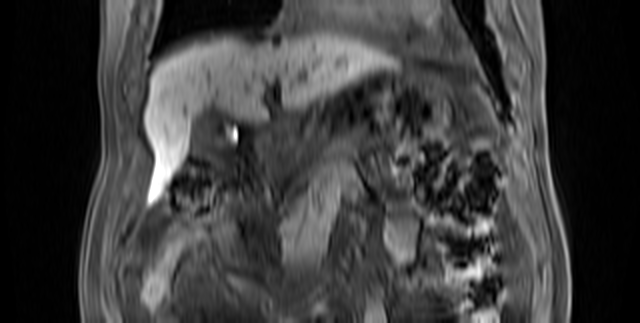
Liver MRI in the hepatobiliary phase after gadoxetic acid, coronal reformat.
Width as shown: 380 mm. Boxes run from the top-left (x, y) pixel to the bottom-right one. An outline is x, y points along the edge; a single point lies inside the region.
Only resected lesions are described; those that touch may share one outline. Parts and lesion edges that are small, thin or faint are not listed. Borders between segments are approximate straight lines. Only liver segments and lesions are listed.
{"Couinaud segment II": "outline 295,35 356,35 358,40 368,40 376,50 386,50 401,64 398,70 370,70 368,75 361,75 358,80 281,80 280,41 293,40", "Couinaud segment III": "outline 282,81 347,81 347,84 341,85 332,95 321,95 306,110 287,110 282,104", "Couinaud segment IV": "outline 221,35 246,45 279,41 279,79 261,97 266,120 239,120 216,105 207,105 190,120 174,100 166,79 168,56", "Couinaud segment V": "outline 149,101 176,101 189,117 189,145 183,160 171,172 169,180 161,188 161,195 154,201 148,198 156,157 144,124", "Couinaud segment VIII": "outline 160,61 165,61 165,79 173,100 150,100 150,82"}
No resected lesion lies on this slice.